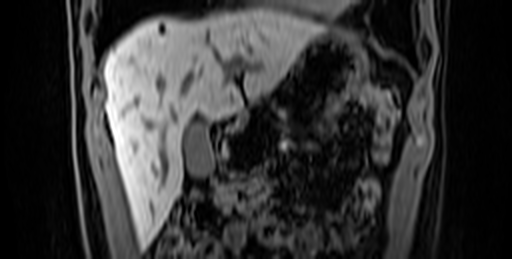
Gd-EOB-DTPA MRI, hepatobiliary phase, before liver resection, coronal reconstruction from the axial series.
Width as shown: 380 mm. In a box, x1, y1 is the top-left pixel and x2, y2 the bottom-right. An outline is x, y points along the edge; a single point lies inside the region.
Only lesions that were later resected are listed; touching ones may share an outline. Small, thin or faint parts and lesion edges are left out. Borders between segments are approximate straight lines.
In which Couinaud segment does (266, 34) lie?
Segment II (left lateral section, superior).
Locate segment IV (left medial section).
x1=194 y1=8 x2=241 y2=120.
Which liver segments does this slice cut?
Segments II, III, IV, V and VIII.
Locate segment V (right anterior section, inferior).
x1=108 y1=109 x2=195 y2=246.